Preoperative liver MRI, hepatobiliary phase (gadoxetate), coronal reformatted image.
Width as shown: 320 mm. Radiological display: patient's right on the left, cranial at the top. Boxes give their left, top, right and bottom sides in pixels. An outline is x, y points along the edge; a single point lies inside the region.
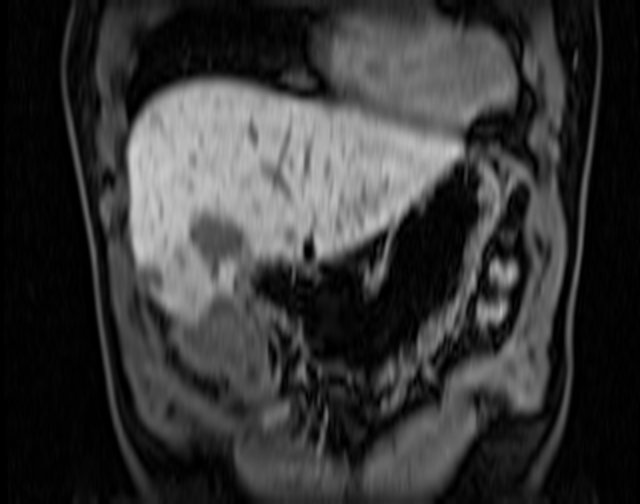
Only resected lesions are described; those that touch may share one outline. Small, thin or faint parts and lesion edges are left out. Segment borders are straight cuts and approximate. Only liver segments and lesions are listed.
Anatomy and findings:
- Segment II (left lateral section, superior): outline (343, 105) (348, 105) (351, 112) (372, 112) (375, 119) (396, 119) (399, 126) (412, 126) (415, 133) (450, 133) (453, 140) (459, 141) (461, 152) (447, 162) (434, 181) (326, 181) (338, 145)
- Segment III (left lateral section, inferior): outline (325, 181) (426, 182) (427, 187) (414, 202) (407, 204) (400, 216) (385, 223) (382, 230) (375, 230) (372, 237) (363, 237) (360, 244) (349, 244) (346, 251) (333, 251) (330, 258) (323, 258) (312, 236) (312, 218)
- Segment IV (left medial section): outline (211, 84) (252, 84) (255, 91) (298, 98) (301, 105) (337, 106) (337, 145) (319, 190) (311, 230) (294, 258) (261, 258) (258, 252) (253, 265) (254, 246) (246, 243) (242, 225) (226, 215) (212, 188)
- Segment V (right anterior section, inferior): outline (211, 188) (251, 246) (251, 264) (233, 267) (231, 285) (251, 295) (243, 306) (253, 327) (267, 330) (276, 391) (231, 391) (226, 377) (201, 377) (170, 334) (176, 316) (138, 278) (132, 189)
- Segment VIII (right anterior section, superior): outline (175, 84) (209, 85) (211, 145) (207, 173) (211, 187) (132, 188) (128, 148) (136, 120) (153, 98) (160, 98) (163, 91) (172, 91)
- Lesion: outline (147, 259) (165, 287) (251, 295) (243, 306) (253, 327) (267, 330) (276, 391) (231, 391) (226, 377) (200, 376) (170, 323) (206, 302) (192, 293) (147, 293) (138, 278) and outline (177, 245) (185, 246) (185, 257) (187, 260) (187, 264) (183, 267) (182, 272) (178, 271) (178, 260) (174, 257) (174, 253) and outline (191, 210) (218, 210) (221, 217) (232, 217) (245, 232) (241, 250) (254, 252) (255, 264) (235, 265) (232, 258) (221, 258) (223, 271) (218, 279) (211, 279) (204, 260) (198, 257) (200, 246) (190, 243); lying in segment V; measuring 92 mm on this slice (largest piece); hypointense relative to the liver